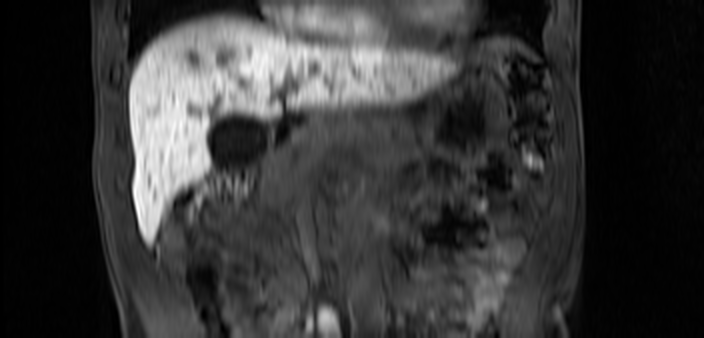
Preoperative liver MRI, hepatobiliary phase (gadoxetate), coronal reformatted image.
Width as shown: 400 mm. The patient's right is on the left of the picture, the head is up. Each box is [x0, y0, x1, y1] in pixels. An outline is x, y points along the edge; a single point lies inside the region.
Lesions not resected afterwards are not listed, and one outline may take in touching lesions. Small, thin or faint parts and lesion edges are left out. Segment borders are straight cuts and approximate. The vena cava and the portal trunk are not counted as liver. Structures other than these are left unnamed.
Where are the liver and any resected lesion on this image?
The liver lies at outline 216,11 244,16 293,42 386,42 389,48 440,53 455,67 448,78 402,105 297,110 286,101 298,80 285,78 271,91 281,107 278,115 267,120 236,110 215,115 205,138 211,159 207,172 169,196 153,241 145,242 134,199 132,75 161,32. The lesion occupies [188, 53, 201, 68], located in S8, longest diameter 10 mm here, hypointense relative to the liver.